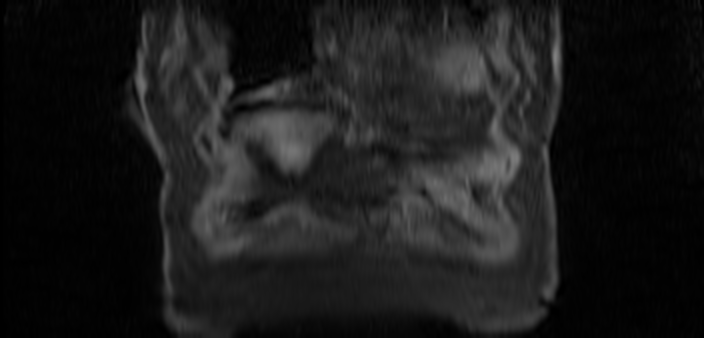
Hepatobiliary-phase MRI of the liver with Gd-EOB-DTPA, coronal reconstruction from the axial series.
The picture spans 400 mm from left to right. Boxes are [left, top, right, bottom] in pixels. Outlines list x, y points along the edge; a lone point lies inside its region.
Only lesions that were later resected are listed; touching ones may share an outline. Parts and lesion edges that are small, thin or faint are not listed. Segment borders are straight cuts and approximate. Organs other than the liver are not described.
{"segment 3": "(281, 132)"}
No resected lesion lies on this slice.